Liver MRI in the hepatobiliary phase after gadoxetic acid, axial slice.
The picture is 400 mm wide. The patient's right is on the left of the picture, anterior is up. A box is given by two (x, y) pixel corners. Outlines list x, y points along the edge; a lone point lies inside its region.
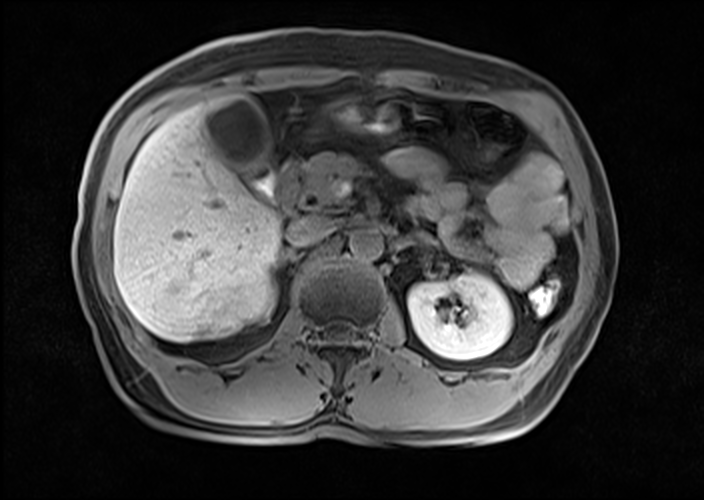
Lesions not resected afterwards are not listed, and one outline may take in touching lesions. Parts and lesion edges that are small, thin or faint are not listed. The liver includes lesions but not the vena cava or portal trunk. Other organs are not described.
The liver occupies (114, 104)-(279, 341). The right back muscle group (paraspinal) is seen at (172, 354)-(331, 419). The left back muscle group (paraspinal) lies at (344, 360)-(509, 425).
This slice passes through no resected lesion.